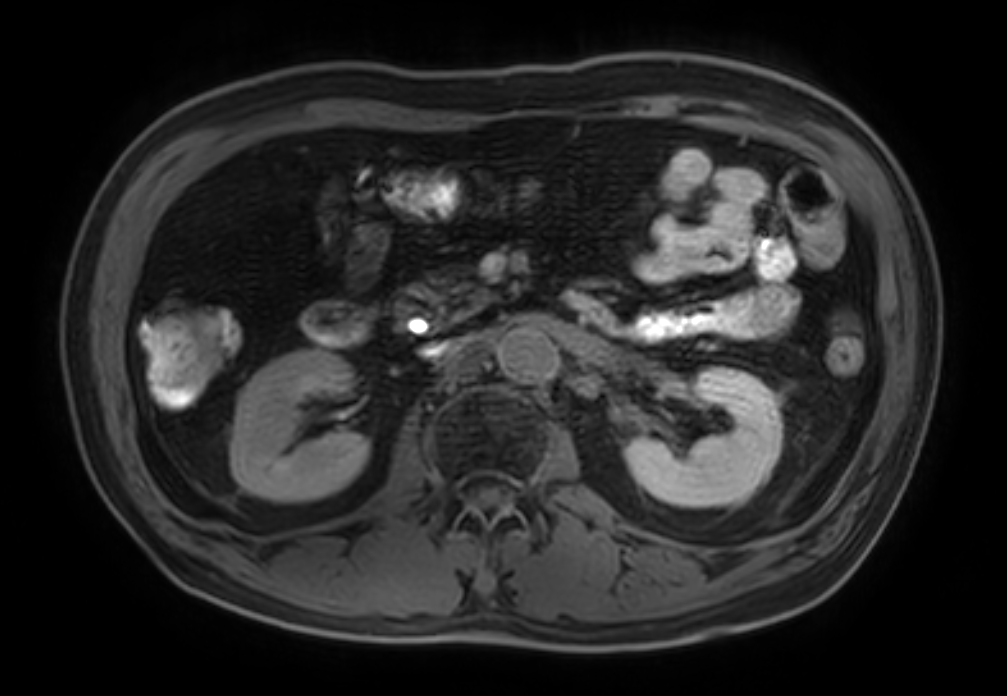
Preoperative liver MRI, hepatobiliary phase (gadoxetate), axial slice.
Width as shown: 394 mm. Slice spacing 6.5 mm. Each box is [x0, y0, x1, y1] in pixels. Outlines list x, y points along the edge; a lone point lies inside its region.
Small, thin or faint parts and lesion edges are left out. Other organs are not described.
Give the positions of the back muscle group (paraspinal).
The right back muscle group (paraspinal) lies at [270, 518, 477, 613]. The left back muscle group (paraspinal) is seen at [499, 515, 708, 619].